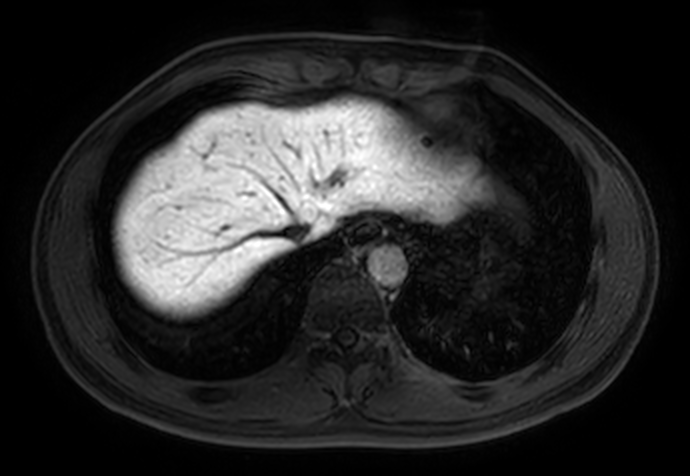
Liver MRI in the hepatobiliary phase after gadoxetic acid, axial image.
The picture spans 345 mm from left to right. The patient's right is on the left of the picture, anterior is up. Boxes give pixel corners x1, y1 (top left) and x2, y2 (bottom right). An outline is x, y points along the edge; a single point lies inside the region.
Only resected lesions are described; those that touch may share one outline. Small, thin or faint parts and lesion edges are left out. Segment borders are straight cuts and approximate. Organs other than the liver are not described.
{"segment I": "x1=304 y1=212 x2=337 y2=237", "segment II": "x1=320 y1=100 x2=489 y2=219", "segment IV": "outline 242,104 280,110 321,106 319,211 300,217 223,143 196,123 208,112", "segment VII": "x1=120 y1=236 x2=287 y2=313", "segment VIII": "outline 192,124 209,132 275,194 289,212 287,223 271,231 250,233 251,237 118,245 116,226 120,208 138,172"}
No lesion that was later resected is cut by this slice.